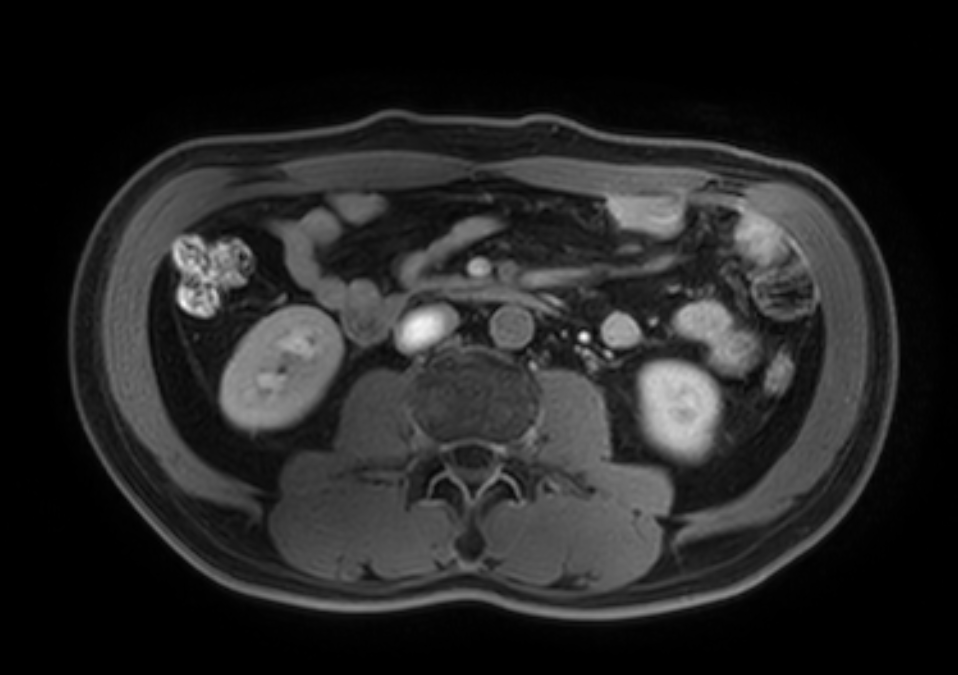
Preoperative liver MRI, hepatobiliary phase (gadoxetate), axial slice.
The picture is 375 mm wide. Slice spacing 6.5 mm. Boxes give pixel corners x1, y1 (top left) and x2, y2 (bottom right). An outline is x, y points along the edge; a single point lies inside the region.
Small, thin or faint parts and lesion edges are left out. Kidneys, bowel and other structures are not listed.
{"right paraspinal muscle group": "outline 361,471 396,471 408,478 406,496 411,500 452,503 455,549 435,569 342,581 295,566 281,555 270,534 273,503 308,485", "left paraspinal muscle group": "outline 556,472 657,522 662,529 657,562 628,583 591,589 584,589 570,574 550,587 527,585 496,571 479,532 485,514 508,496 530,498 539,481"}